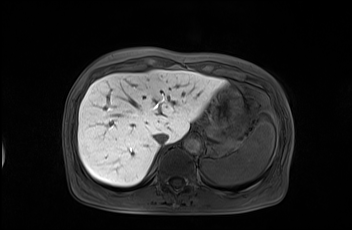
Gd-EOB-DTPA MRI, hepatobiliary phase, before liver resection, axial image.
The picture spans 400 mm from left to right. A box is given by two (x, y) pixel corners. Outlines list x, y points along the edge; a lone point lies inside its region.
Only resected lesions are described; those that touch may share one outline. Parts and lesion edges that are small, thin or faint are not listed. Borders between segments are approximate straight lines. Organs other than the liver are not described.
{"segment I (caudate lobe)": "(176, 129)", "segment II (left lateral section, superior)": "(184, 94)", "segment IV (left medial section)": "(143, 89)", "segment VII (right posterior section, superior)": "(121, 162)", "segment VIII (right anterior section, superior)": "(105, 112)"}
No lesion that was later resected is cut by this slice.